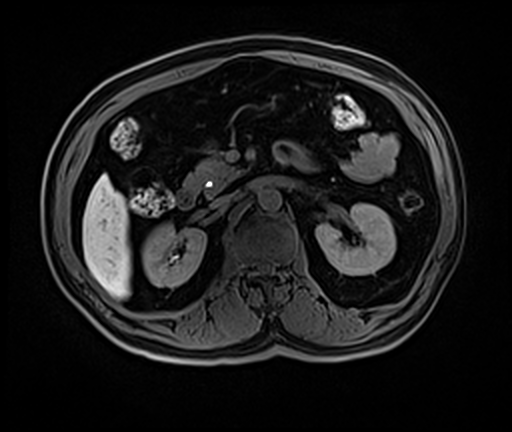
Liver MRI in the hepatobiliary phase after gadoxetic acid, axial image.
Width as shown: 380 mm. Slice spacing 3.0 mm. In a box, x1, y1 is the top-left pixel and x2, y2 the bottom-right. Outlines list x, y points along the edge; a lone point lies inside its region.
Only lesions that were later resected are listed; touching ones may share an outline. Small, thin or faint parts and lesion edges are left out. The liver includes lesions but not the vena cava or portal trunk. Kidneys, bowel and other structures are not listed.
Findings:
- Liver: outline 102,174 107,176 111,187 125,198 129,216 127,251 131,258 133,297 122,297 108,291 92,275 84,259 84,210 90,199 92,186
- Right paraspinal musculature: outline 226,294 237,294 242,302 248,294 259,298 259,305 247,306 259,320 249,337 205,347 192,347 174,337 178,324 200,310 211,324 212,306
- Left paraspinal musculature: outline 280,290 287,292 290,304 298,292 305,292 326,310 330,304 335,304 361,318 363,329 353,339 335,341 316,341 294,335 282,321 286,308 281,303 274,303 272,297